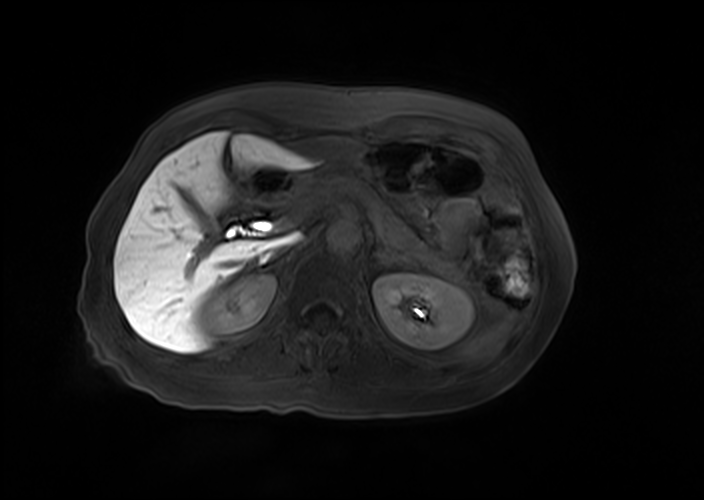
Gd-EOB-DTPA MRI, hepatobiliary phase, before liver resection, axial image.
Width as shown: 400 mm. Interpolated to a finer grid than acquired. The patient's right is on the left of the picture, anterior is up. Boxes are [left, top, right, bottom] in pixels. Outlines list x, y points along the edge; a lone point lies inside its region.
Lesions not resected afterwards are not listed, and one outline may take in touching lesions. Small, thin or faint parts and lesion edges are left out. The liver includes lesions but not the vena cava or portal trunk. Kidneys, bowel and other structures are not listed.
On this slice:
- Liver: outline 212,132 229,132 221,150 221,171 229,184 225,203 206,205 175,179 167,182 197,222 201,239 210,246 273,240 292,232 301,232 301,239 265,253 254,247 241,267 210,283 195,314 209,347 184,353 144,339 128,323 114,291 114,254 132,204 154,168 168,154 and box [232, 134, 315, 169]
- Right paraspinal muscle group: (266, 358)
- Left paraspinal muscle group: (371, 366)
No resected lesion lies on this slice.